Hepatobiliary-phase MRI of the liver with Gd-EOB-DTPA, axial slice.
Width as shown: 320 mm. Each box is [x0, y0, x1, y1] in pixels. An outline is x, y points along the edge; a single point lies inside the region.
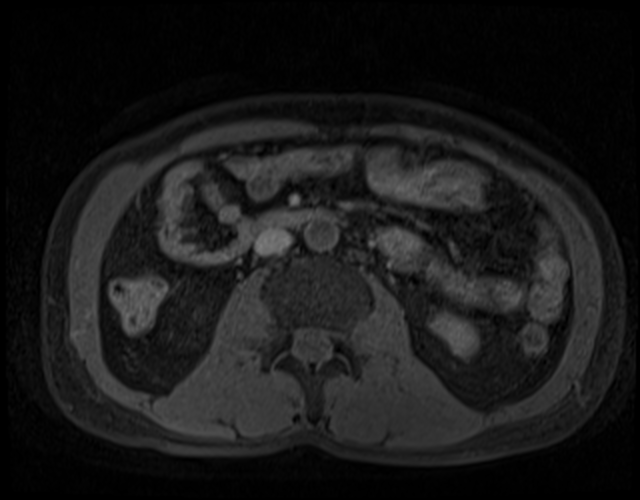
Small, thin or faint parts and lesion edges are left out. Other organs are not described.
The right paraspinal muscle group occupies [160, 372, 303, 433]. The left paraspinal muscle group occupies [326, 378, 475, 443].